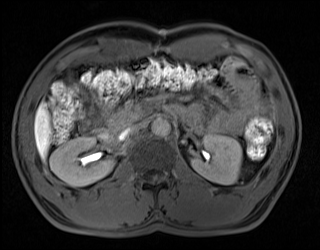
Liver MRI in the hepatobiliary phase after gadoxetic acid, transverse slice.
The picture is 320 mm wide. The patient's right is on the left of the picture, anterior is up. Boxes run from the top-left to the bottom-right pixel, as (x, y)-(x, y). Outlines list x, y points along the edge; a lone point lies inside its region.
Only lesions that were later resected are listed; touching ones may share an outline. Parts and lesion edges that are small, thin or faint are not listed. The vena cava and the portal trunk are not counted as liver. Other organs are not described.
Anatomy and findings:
- Liver: outline (41, 105) (44, 107) (48, 116) (47, 147) (43, 156) (38, 149) (35, 136) (35, 118)
- Right paraspinal muscle group: outline (120, 187) (133, 188) (136, 200) (141, 198) (142, 192) (147, 192) (151, 196) (151, 206) (141, 221) (130, 226) (128, 226) (125, 221) (117, 226) (94, 226) (79, 220) (74, 214) (74, 204) (81, 195) (91, 191)
- Left paraspinal muscle group: outline (183, 182) (208, 186) (213, 191) (214, 196) (219, 194) (240, 196) (244, 202) (244, 210) (238, 217) (216, 224) (194, 224) (191, 220) (171, 218) (160, 204) (159, 195) (162, 191) (173, 191)